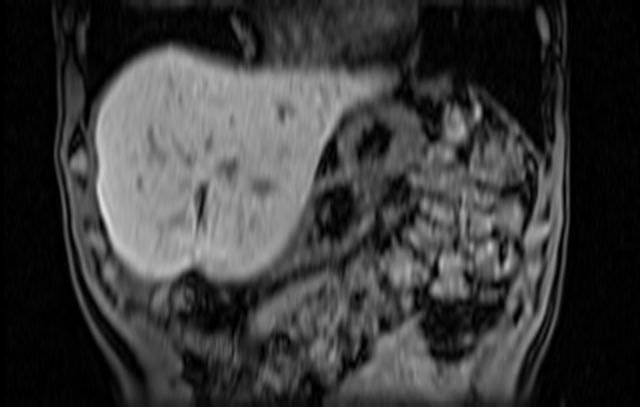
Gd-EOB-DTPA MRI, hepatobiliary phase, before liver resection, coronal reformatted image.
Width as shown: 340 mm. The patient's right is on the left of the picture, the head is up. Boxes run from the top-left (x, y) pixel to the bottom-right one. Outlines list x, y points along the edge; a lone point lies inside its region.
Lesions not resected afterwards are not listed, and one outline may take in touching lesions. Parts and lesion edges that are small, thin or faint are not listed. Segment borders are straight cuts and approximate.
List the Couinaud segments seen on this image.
S2, S3, S4 and S8.
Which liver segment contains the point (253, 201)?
S3.